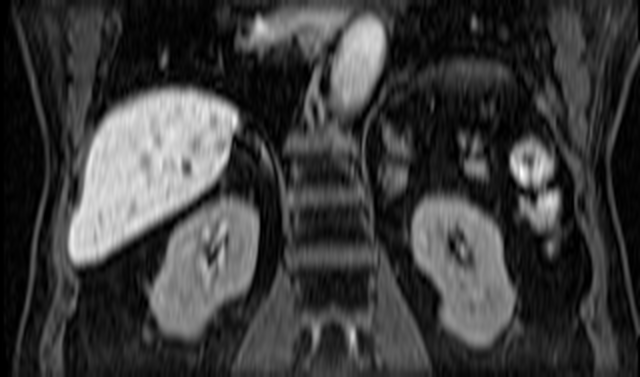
Preoperative liver MRI, hepatobiliary phase (gadoxetate), coronal reconstruction from the axial series.
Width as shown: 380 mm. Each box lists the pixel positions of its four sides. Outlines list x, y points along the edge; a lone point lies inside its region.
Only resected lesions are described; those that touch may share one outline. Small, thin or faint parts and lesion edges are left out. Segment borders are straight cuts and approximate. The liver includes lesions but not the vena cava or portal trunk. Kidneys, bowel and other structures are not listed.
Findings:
- Liver: outline (163, 88) (188, 88) (191, 94) (224, 100) (243, 113) (223, 175) (215, 187) (176, 217) (145, 229) (102, 264) (71, 264) (70, 225) (84, 198) (82, 178) (90, 169) (90, 142) (98, 134) (100, 119) (113, 106) (128, 106) (141, 94) (160, 94)
- Spleen: outline (385, 130) (392, 130) (393, 131) (395, 139) (397, 141) (400, 141) (401, 145) (405, 148) (405, 151) (407, 154) (406, 158) (393, 158) (392, 157) (390, 148) (388, 146) (384, 145) (384, 142) (386, 139) (386, 136) (384, 134)
No lesion that was later resected is cut by this slice.